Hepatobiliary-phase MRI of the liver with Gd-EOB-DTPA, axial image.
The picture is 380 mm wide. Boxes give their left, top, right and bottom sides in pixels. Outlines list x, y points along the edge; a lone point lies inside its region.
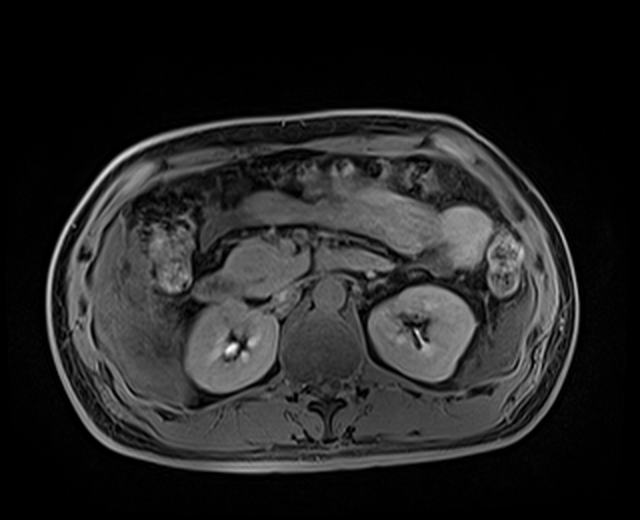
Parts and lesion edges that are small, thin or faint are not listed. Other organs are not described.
The right paraspinal muscle group (erector spinae) lies at outline (270, 400) (317, 418) (321, 439) (314, 439) (304, 429) (303, 437) (295, 443) (206, 449) (182, 447) (162, 435) (166, 422) (183, 424) (198, 416). Left paraspinal muscle group (erector spinae): outline (388, 388) (399, 388) (420, 402) (440, 406) (491, 396) (499, 408) (499, 421) (461, 439) (394, 441) (384, 439) (381, 433) (354, 437) (355, 425) (348, 425) (341, 433) (336, 431) (336, 418) (344, 410) (363, 406) (376, 390).